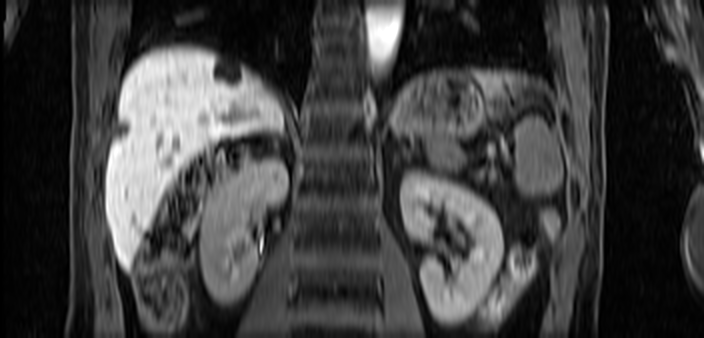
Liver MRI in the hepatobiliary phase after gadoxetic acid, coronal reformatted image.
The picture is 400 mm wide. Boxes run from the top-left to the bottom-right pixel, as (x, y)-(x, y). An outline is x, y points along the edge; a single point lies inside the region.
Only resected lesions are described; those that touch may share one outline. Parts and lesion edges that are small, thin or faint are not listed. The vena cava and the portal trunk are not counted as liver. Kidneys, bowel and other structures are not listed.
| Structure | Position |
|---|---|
| liver | outline (158, 48) (205, 48) (219, 58) (236, 58) (251, 74) (259, 75) (285, 114) (280, 131) (249, 131) (246, 136) (216, 142) (214, 147) (203, 147) (187, 157) (157, 202) (149, 230) (141, 233) (145, 246) (133, 254) (131, 273) (123, 274) (106, 225) (104, 175) (110, 138) (118, 135) (114, 130) (116, 107) (130, 64) |
| spleen | outline (426, 143) (453, 143) (455, 151) (461, 154) (461, 157) (453, 157) (451, 159) (451, 162) (456, 164) (457, 167) (435, 168) (434, 165) (436, 159) (432, 157) (430, 149) (426, 146) and outline (523, 121) (538, 121) (553, 138) (561, 172) (559, 183) (552, 189) (525, 189) (518, 183) (522, 165) (516, 151) (516, 133) |